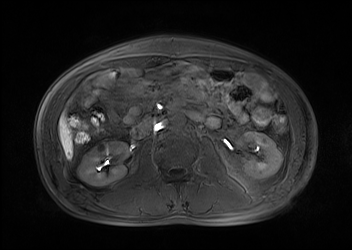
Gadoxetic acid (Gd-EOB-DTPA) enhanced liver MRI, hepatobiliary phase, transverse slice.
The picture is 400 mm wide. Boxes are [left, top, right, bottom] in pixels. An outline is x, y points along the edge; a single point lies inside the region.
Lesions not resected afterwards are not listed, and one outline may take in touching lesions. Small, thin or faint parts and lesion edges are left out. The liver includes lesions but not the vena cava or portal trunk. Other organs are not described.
The liver occupies [60, 118, 71, 158]. Right paraspinal muscle group (erector spinae): (157, 201). The left paraspinal muscle group (erector spinae) is seen at (209, 198).
This slice passes through no resected lesion.